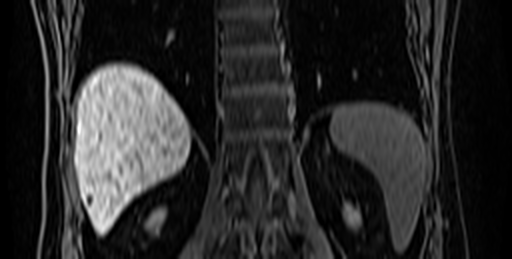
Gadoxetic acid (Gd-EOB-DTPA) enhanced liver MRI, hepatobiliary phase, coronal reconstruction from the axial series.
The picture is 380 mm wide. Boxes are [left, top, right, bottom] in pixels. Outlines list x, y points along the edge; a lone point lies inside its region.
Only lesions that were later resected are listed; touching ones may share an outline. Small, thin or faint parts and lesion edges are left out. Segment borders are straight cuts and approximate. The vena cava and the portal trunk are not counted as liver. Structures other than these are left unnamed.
{"liver": "outline 102,65 137,65 143,73 154,77 185,118 189,130 189,152 180,169 170,177 163,177 154,185 149,185 141,193 135,193 119,211 109,229 104,234 99,234 92,225 92,219 80,193 74,154 82,90 88,78", "spleen": "outline 341,105 388,105 408,117 421,138 421,197 415,203 413,237 404,250 392,241 386,195 378,175 343,153 330,136 332,114"}